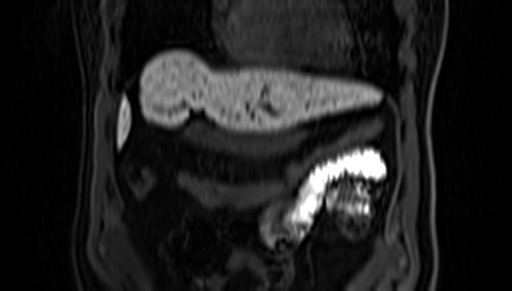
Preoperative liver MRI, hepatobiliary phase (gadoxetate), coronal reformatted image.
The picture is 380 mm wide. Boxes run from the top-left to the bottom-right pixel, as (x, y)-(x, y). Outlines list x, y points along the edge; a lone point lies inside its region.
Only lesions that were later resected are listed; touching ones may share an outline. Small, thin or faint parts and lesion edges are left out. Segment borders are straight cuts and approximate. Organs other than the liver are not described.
Couinaud segment II: outline (236, 69) (293, 69) (295, 73) (305, 73) (307, 77) (333, 77) (335, 81) (352, 81) (355, 85) (368, 85) (379, 96) (222, 96). Couinaud segment III is seen at outline (217, 97) (379, 99) (372, 104) (355, 104) (352, 108) (339, 108) (336, 112) (323, 112) (321, 116) (299, 120) (297, 124) (291, 124) (289, 128) (279, 128) (277, 132) (234, 132) (232, 128) (222, 128) (208, 116) (206, 106). Couinaud segment IV occupies outline (174, 49) (191, 53) (213, 73) (233, 75) (221, 96) (211, 100) (205, 108) (191, 108) (181, 124) (158, 124) (146, 116) (142, 107) (140, 77) (154, 57) (172, 53). Couinaud segment V occupies outline (123, 105) (126, 105) (129, 110) (129, 128) (125, 134) (125, 140) (118, 144) (118, 118).
No resected lesion lies on this slice.